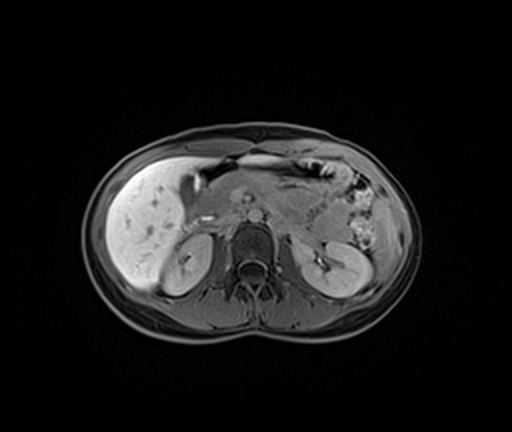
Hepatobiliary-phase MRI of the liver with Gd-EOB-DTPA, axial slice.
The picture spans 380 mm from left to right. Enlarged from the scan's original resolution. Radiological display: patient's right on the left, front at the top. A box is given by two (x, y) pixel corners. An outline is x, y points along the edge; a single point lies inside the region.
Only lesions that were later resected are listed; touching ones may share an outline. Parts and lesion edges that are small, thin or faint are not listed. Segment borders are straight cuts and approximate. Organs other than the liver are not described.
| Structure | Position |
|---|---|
| segment 3 | outline (256, 154) (273, 156) (277, 158) (277, 161) (270, 161) (269, 163) (242, 163) (240, 161) (244, 156) (255, 156) |
| segment 4 | outline (180, 158) (207, 158) (208, 160) (213, 160) (213, 161) (211, 163) (206, 163) (205, 165) (192, 165) (191, 167) (188, 167) (186, 169) (184, 162) |
| segment 5 | outline (170, 158) (179, 158) (185, 166) (177, 186) (177, 195) (183, 208) (183, 219) (179, 227) (106, 227) (108, 210) (118, 192) (150, 164) |
| segment 6 | outline (106, 228) (177, 228) (177, 237) (163, 260) (157, 281) (153, 285) (136, 287) (124, 277) (108, 251) |